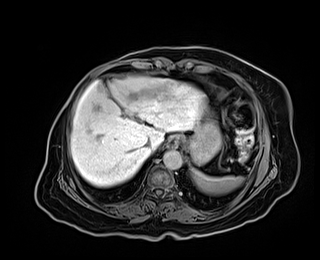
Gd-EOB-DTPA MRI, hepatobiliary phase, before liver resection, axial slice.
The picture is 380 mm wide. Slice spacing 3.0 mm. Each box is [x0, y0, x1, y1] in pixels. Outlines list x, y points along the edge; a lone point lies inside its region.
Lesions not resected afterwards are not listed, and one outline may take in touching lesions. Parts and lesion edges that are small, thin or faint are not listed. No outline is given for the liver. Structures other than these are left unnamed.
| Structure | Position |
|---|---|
| spleen | outline 190,172 192,172 203,180 210,182 234,180 239,177 242,177 243,180 239,185 230,189 228,191 225,191 223,193 219,194 213,194 204,191 198,187 191,180 189,174 |